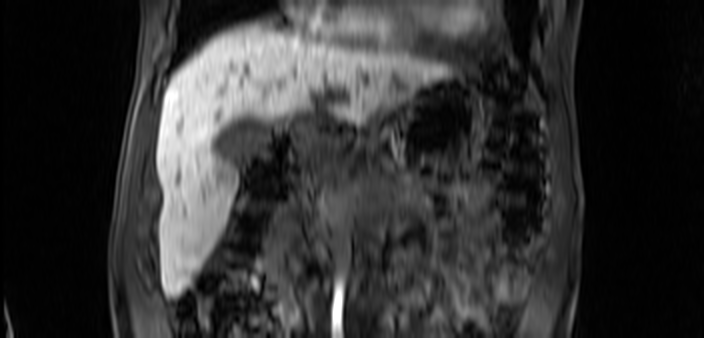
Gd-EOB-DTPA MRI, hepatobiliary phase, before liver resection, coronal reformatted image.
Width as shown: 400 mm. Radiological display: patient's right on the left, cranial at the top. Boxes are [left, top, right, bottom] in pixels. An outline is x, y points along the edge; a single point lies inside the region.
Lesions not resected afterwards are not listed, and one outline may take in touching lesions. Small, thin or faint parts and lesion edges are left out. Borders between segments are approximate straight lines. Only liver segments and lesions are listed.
Findings:
- S2: outline 343,42 349,48 355,48 357,53 386,53 389,58 424,63 427,69 442,69 445,77 419,78 420,89 341,89 338,83 328,83 328,75 336,48
- S3: outline 348,90 413,90 413,93 397,94 394,99 385,99 382,105 377,105 369,112 365,120 346,120 344,115 336,114 332,101 340,100
- S4: outline 293,37 341,43 325,88 313,96 313,109 226,125 229,111 260,100 278,83 292,56 288,43
- S5: outline 159,126 221,127 213,151 241,175 227,225 217,239 211,257 203,265 203,273 197,274 176,300 166,299 160,273 158,239 164,191 160,188 156,167
- S8: outline 245,16 268,16 280,26 294,26 303,33 287,43 291,56 277,83 271,83 260,99 249,99 246,105 229,110 223,117 224,126 161,126 162,91 172,70 219,26 242,21